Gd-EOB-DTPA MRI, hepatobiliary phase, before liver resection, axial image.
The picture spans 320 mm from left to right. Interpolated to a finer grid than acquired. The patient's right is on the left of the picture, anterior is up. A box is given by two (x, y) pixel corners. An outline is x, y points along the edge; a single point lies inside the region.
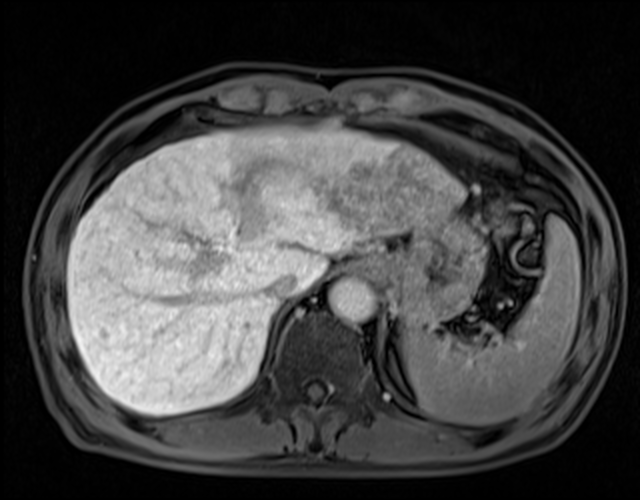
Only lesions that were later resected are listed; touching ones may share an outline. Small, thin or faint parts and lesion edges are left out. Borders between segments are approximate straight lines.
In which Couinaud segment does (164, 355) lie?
Segment 7.
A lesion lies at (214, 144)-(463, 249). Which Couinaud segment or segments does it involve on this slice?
Segment 2, partly also segment 4.
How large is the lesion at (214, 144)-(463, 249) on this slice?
About 125 mm.
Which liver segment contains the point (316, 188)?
Segment 2.
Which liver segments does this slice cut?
Segments 1, 2, 4, 7 and 8.
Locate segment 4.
Outline (214, 128) (237, 130) (259, 243) (263, 246) (255, 257) (204, 237) (104, 187) (116, 172) (150, 150).